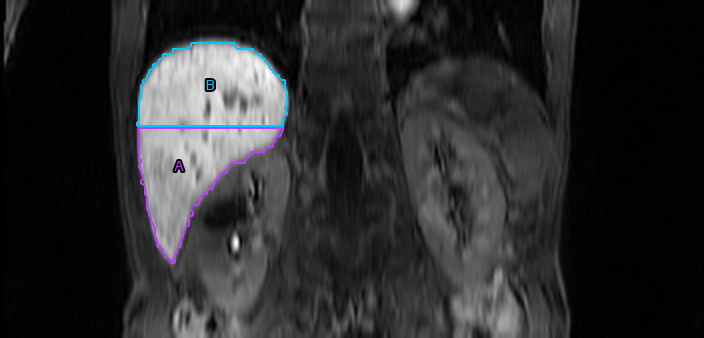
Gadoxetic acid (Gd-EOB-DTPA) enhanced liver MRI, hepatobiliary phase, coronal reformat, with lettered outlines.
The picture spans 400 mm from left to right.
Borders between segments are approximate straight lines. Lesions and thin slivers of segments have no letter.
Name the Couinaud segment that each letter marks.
A: S6
B: S7